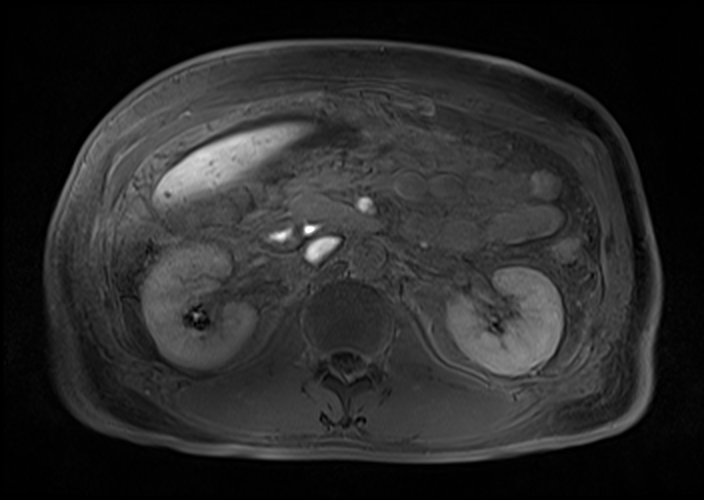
Liver MRI in the hepatobiliary phase after gadoxetic acid, axial slice.
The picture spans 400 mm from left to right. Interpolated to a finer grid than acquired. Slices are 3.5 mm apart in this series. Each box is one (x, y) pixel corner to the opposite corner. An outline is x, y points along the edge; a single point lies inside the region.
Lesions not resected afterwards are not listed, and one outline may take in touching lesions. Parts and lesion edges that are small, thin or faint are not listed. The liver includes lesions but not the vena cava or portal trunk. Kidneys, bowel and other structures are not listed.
The liver is seen at outline 280,122 305,122 315,127 243,175 226,179 175,205 152,207 158,180 198,148 220,138. Right back muscle group (paraspinal): (176, 378) to (345, 437). The left back muscle group (paraspinal) is seen at (354, 374) to (519, 443).